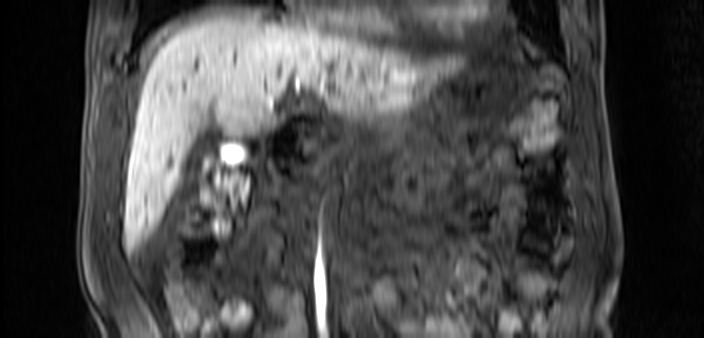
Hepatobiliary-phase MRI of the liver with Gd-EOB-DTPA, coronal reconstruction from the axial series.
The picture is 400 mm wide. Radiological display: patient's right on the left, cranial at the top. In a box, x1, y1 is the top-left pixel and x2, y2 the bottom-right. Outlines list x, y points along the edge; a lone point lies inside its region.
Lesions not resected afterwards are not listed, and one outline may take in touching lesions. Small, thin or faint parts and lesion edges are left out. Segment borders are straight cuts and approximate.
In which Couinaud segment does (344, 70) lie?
S2.
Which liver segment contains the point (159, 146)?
S5.
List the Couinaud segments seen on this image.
S2, S3, S4, S5 and S8.